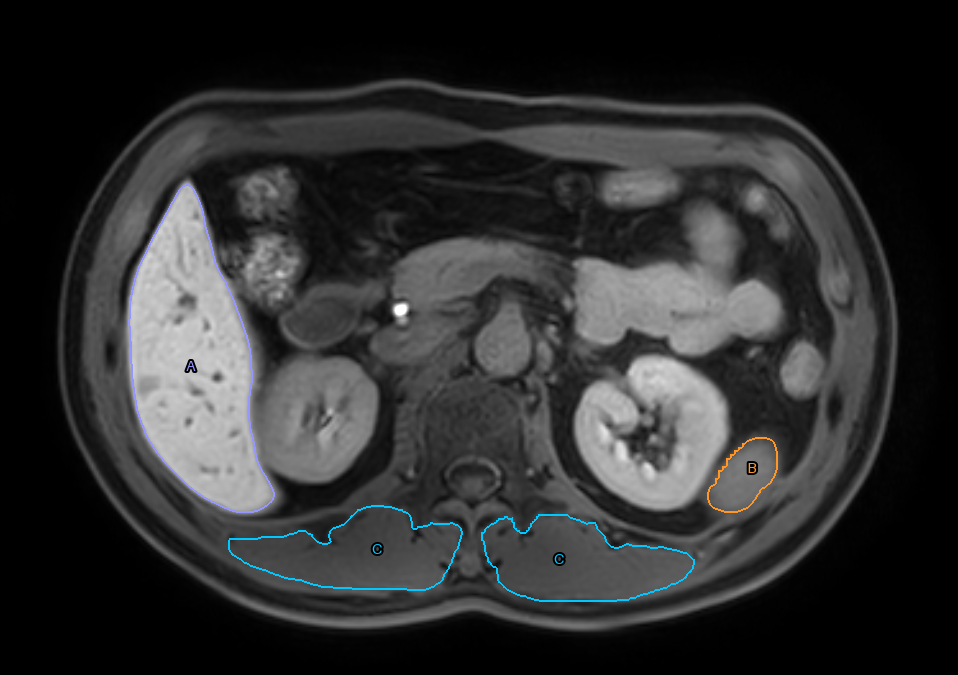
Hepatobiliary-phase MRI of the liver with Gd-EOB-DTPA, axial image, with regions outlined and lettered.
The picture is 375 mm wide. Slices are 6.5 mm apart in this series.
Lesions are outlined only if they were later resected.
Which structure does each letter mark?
A: liver
B: spleen
C: paraspinal musculature